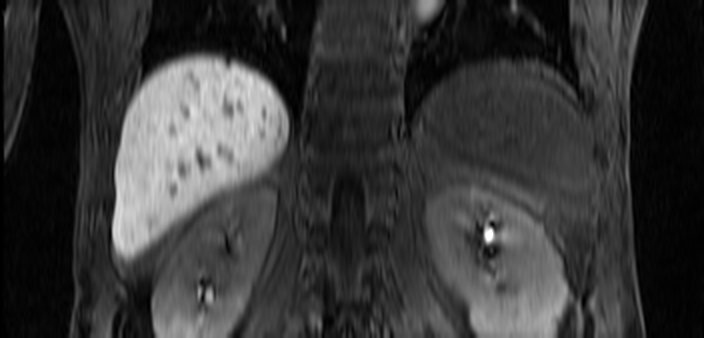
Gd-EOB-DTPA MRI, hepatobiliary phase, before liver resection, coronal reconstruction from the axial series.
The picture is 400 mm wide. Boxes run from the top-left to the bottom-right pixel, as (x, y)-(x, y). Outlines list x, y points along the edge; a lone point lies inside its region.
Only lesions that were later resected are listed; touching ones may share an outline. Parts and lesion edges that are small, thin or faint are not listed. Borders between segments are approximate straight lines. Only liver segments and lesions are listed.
{"S6": "outline (115, 169) (263, 169) (263, 172) (249, 173) (242, 184) (227, 184) (224, 189) (205, 194) (164, 237) (153, 242) (138, 258) (125, 263) (116, 257) (112, 246)", "S7": "(116, 53)-(287, 168)"}